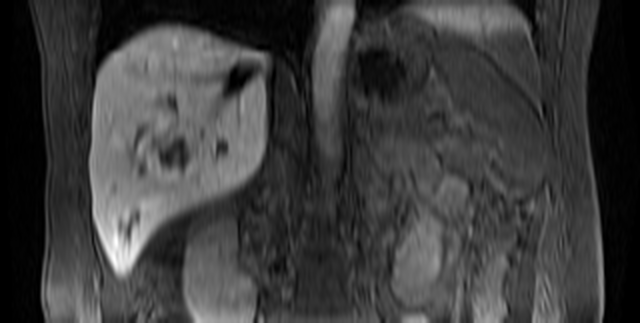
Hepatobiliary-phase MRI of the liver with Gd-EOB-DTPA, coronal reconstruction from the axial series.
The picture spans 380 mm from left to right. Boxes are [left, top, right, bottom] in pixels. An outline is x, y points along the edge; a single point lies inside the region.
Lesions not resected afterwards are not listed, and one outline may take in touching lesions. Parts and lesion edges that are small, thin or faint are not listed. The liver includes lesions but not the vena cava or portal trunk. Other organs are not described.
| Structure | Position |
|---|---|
| liver | box [90, 26, 265, 276] and point (466, 22) |
| spleen | outline 393,10 410,10 437,36 470,41 521,93 547,139 542,209 492,172 498,144 476,131 486,124 454,101 430,55 402,49 424,42 394,34 |
| focal liver lesion | [138, 123, 201, 168]; longest diameter 39 mm here |